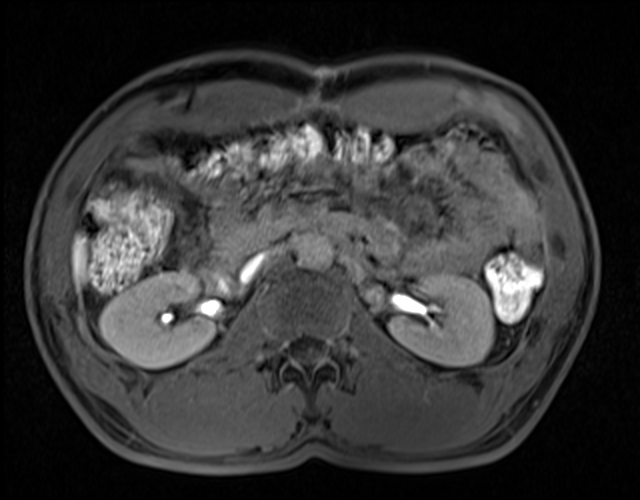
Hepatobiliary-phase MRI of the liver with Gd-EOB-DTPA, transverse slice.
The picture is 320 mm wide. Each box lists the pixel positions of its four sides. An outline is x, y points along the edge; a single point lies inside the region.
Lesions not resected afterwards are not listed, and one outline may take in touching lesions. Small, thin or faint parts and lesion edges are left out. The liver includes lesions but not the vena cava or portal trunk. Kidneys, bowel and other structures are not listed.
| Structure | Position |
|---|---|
| right back muscle group (paraspinal) | outline (246, 370) (261, 372) (272, 396) (279, 396) (291, 384) (303, 400) (291, 435) (267, 451) (259, 445) (247, 449) (184, 447) (170, 441) (146, 411) (146, 394) (158, 382) (239, 374) |
| left back muscle group (paraspinal) | outline (378, 368) (471, 384) (483, 400) (479, 423) (463, 441) (441, 447) (380, 447) (338, 435) (320, 405) (322, 390) (335, 388) (338, 394) (353, 396) (360, 372) |
This slice passes through no resected lesion.